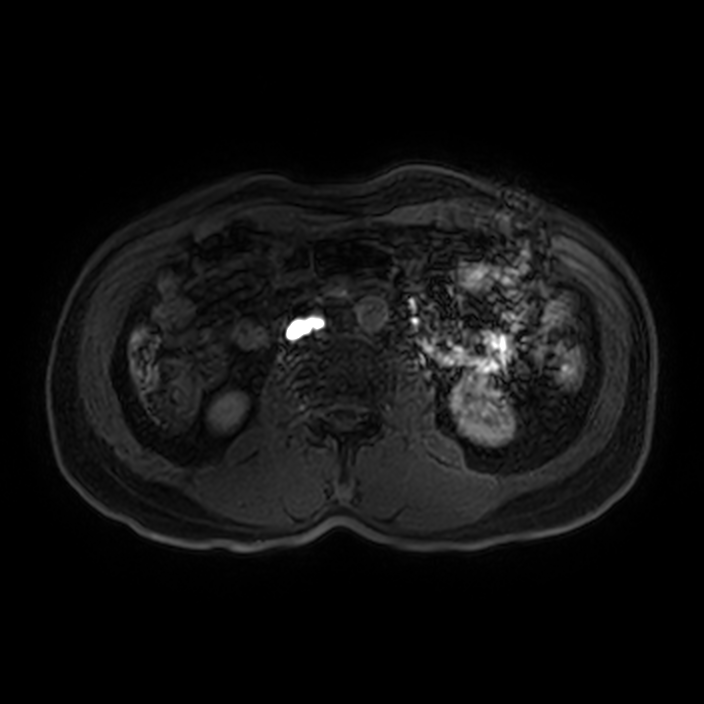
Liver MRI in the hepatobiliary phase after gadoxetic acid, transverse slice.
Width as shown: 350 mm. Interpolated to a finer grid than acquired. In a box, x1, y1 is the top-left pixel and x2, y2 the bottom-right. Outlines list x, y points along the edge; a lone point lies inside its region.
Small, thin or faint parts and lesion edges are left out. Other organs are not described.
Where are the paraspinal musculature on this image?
The right paraspinal musculature occupies outline 272,440 287,440 308,452 327,448 341,458 339,473 323,482 329,492 327,505 291,523 260,523 228,515 202,495 200,480 243,468 248,460 267,454. The left paraspinal musculature occupies outline 390,438 405,438 406,446 429,452 456,470 495,478 499,484 497,497 459,525 406,527 372,517 366,509 366,480 358,469 360,452.